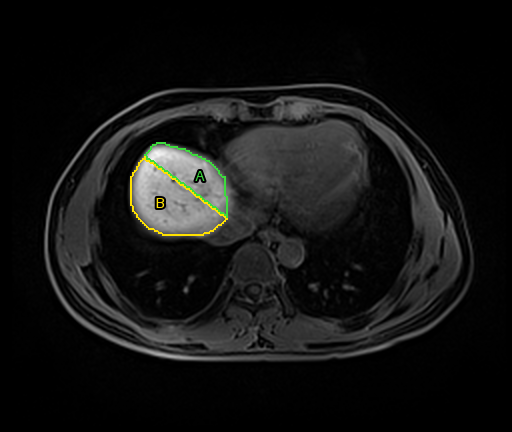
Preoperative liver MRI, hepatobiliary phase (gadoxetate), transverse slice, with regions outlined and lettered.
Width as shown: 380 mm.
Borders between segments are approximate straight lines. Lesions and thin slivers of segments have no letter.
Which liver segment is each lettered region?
A: segment IV (left medial section)
B: segment VIII (right anterior section, superior)